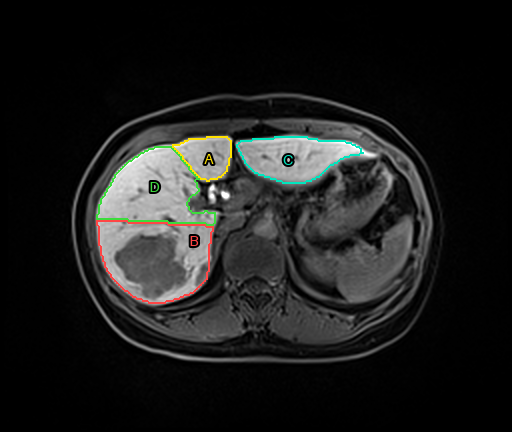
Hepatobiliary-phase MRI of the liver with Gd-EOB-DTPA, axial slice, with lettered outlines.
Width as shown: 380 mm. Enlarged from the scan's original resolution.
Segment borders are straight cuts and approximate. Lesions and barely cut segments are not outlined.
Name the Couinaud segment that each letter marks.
A: segment IV (left medial section)
B: segment VI (right posterior section, inferior)
C: segment III (left lateral section, inferior)
D: segment V (right anterior section, inferior)